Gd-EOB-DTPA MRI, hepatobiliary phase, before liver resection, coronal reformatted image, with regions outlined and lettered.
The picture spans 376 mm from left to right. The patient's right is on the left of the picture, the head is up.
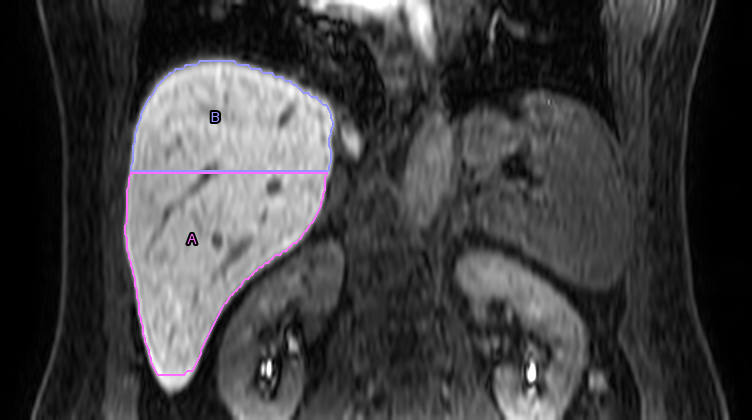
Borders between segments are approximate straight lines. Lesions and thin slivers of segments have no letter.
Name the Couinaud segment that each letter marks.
A: segment 6
B: segment 7